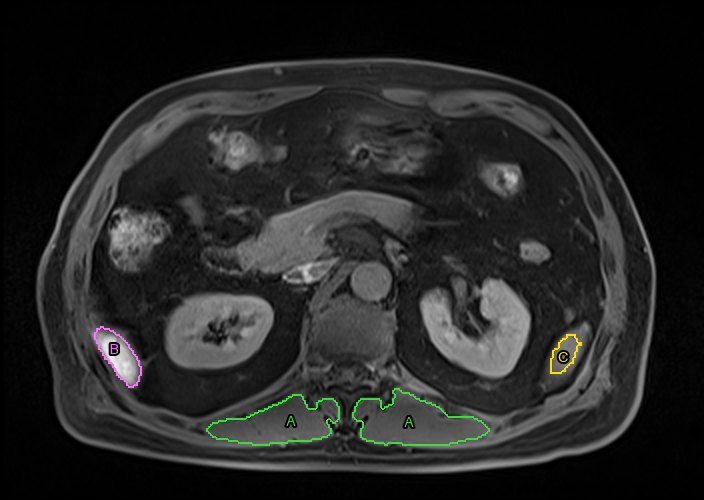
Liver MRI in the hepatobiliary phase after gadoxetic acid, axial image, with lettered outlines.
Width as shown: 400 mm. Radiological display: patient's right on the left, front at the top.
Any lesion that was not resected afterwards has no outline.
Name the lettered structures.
A: paraspinal muscle group
B: liver
C: spleen